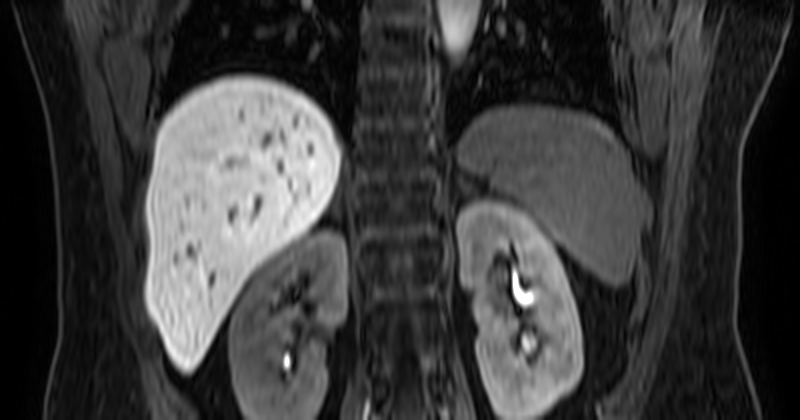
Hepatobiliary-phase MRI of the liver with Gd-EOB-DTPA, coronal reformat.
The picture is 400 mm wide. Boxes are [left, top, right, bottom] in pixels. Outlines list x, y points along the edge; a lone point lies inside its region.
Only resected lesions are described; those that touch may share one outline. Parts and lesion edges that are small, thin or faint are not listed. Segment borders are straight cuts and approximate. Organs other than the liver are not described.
Segment 6 lies at outline 154,168 337,168 337,178 323,210 306,231 273,251 245,277 211,342 190,371 183,371 168,354 146,302 150,258 146,197. Segment 7 lies at outline 229,76 260,76 284,84 310,100 331,125 339,149 339,166 154,167 158,133 168,113 197,88.
No lesion that was later resected is cut by this slice.